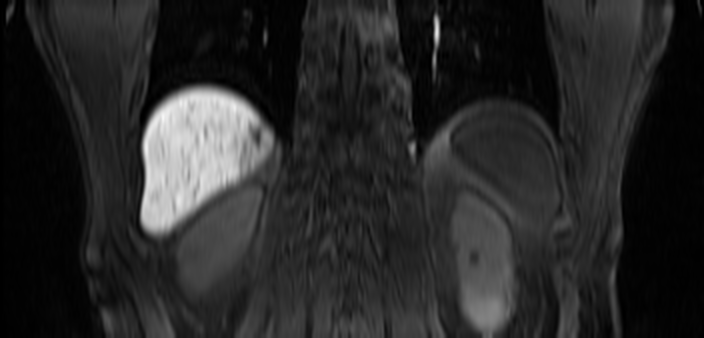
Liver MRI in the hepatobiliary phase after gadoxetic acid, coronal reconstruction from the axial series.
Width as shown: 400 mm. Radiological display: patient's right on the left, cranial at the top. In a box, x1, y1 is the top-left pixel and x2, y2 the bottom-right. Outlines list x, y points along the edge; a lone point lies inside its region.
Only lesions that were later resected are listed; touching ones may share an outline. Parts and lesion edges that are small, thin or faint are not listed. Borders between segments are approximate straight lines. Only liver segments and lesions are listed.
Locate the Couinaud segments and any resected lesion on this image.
Couinaud segment VI occupies outline 143,142 272,142 273,146 262,163 241,173 236,184 217,189 208,200 195,205 172,231 149,231 142,225 146,183. Couinaud segment VII: outline 179,90 230,90 233,95 242,95 249,106 257,107 261,112 259,120 264,121 275,135 270,142 145,142 152,112.
This slice passes through no resected lesion.